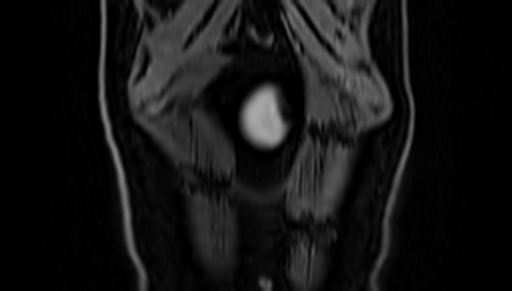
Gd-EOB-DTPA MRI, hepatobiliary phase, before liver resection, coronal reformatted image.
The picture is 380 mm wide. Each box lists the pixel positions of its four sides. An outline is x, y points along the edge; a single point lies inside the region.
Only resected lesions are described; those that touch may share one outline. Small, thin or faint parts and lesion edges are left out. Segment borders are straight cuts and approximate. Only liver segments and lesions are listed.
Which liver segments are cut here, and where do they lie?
Segment 3 lies at (262, 122).
This slice passes through no resected lesion.